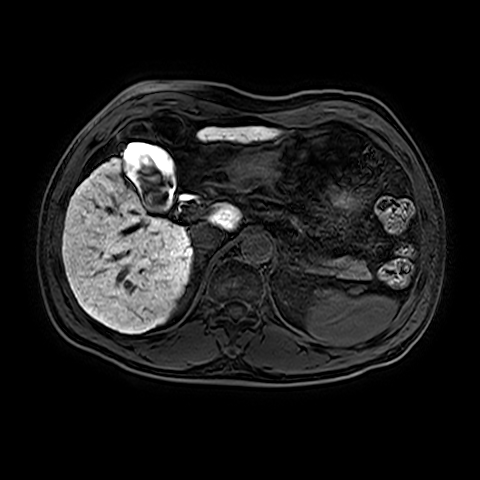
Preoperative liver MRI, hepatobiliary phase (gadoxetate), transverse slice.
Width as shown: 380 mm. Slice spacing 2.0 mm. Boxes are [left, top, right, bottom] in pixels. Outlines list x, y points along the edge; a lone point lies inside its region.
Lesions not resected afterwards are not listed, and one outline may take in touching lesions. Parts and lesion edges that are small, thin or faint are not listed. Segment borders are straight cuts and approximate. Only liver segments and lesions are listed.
On this slice:
- Segment I: (225, 215)
- Segment III: (251, 133)
- Segment V: (104, 216)
- Segment VI: (132, 291)
No resected lesion lies on this slice.